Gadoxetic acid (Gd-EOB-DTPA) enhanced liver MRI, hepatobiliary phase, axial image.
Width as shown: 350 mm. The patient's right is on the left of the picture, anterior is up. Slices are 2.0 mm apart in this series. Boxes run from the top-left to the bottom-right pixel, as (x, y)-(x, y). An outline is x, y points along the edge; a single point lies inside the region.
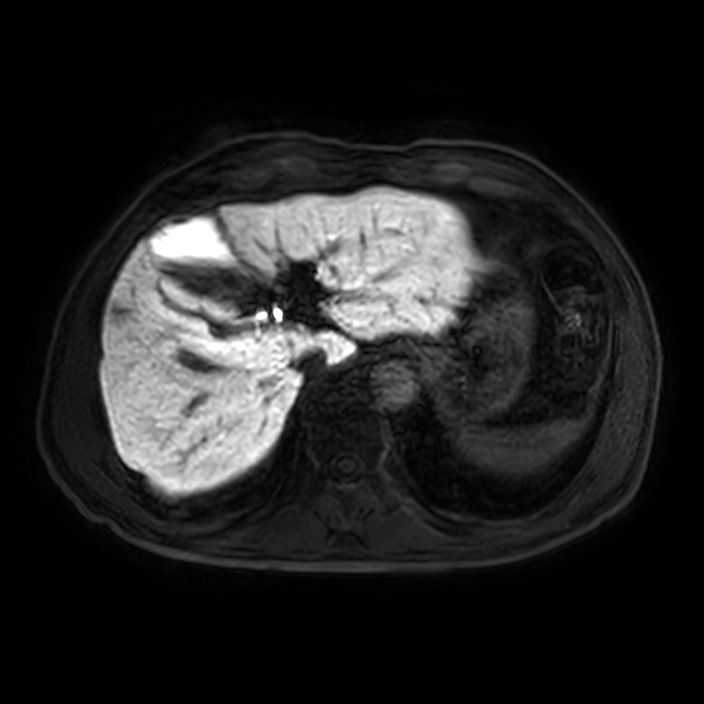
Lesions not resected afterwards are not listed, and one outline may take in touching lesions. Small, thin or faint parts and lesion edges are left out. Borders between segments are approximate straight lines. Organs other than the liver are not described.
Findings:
- Couinaud segment I: outline (320, 330) (339, 330) (351, 336) (355, 340) (355, 351) (343, 361) (333, 365) (330, 365) (324, 354) (317, 349) (308, 349) (299, 353) (296, 351) (294, 347) (296, 334)
- Couinaud segment III: outline (374, 188) (439, 200) (463, 222) (467, 245) (479, 267) (453, 306) (451, 319) (435, 331) (400, 329) (373, 337) (344, 333) (330, 313) (334, 292) (320, 277) (318, 260) (294, 257) (278, 204) (300, 196) (345, 198)
- Couinaud segment IV: outline (238, 204) (277, 204) (291, 238) (293, 257) (280, 259) (273, 273) (260, 271) (236, 247) (222, 210)
- Couinaud segment VII: outline (278, 364) (287, 364) (301, 379) (281, 431) (267, 451) (243, 471) (205, 489) (166, 491) (122, 459) (102, 386) (118, 382) (179, 382) (210, 372)
- Couinaud segment VIII: outline (136, 254) (143, 256) (160, 278) (188, 296) (225, 310) (231, 316) (225, 326) (228, 334) (291, 334) (297, 355) (289, 363) (222, 369) (179, 381) (118, 381) (102, 385) (102, 334) (108, 306) (126, 264)
- Liver lesion: outline (114, 300) (119, 300) (131, 308) (133, 312) (131, 321) (121, 325) (112, 323) (108, 306); lying in Couinaud segment VIII; measuring 14 mm on this slice; darker than the surrounding parenchyma